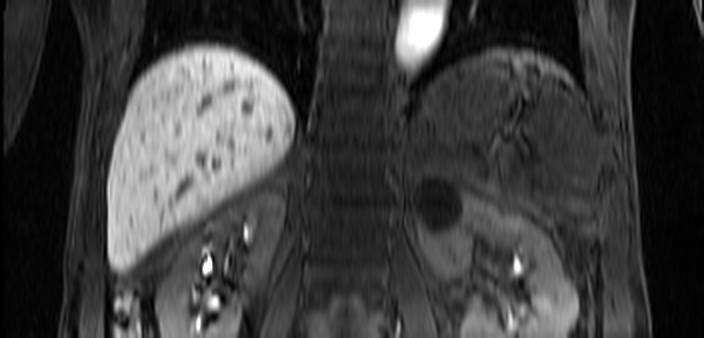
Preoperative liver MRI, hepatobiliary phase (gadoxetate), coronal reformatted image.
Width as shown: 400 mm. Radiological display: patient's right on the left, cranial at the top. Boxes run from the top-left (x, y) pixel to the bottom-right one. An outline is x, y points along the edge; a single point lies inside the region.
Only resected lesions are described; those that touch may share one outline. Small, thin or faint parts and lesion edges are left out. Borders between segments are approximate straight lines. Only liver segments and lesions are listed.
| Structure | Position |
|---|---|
| segment 6 | outline 109,169 267,169 267,172 257,173 254,179 248,179 238,189 231,189 229,194 221,194 192,221 187,221 176,231 169,231 136,268 131,268 128,274 115,274 108,262 106,191 |
| segment 7 | (110, 42) to (295, 168) |